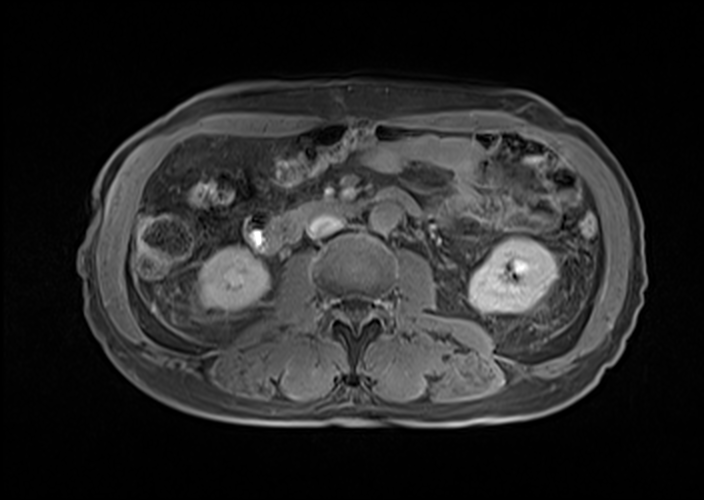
Gd-EOB-DTPA MRI, hepatobiliary phase, before liver resection, transverse slice.
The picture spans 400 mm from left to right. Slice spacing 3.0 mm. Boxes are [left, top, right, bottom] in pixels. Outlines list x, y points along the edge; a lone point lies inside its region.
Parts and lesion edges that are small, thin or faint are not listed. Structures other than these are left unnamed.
Right paraspinal muscle group (erector spinae): [216, 340, 345, 401]. Left paraspinal muscle group (erector spinae): [368, 340, 503, 403].